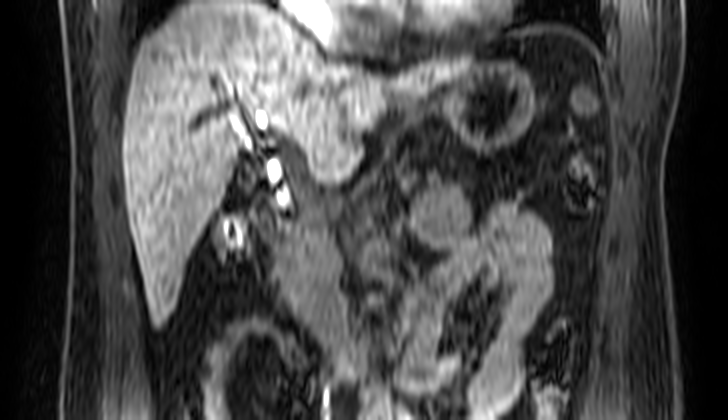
Preoperative liver MRI, hepatobiliary phase (gadoxetate), coronal reformat.
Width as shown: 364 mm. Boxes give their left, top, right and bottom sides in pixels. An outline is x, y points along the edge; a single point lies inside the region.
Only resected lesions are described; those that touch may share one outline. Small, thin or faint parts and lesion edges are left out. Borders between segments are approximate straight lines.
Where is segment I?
Outline (327, 104) (334, 104) (343, 113) (361, 145) (355, 170) (342, 183) (321, 183) (312, 174) (306, 153) (294, 134) (303, 120).
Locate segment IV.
Outline (301, 44) (310, 44) (323, 64) (321, 70) (317, 73) (315, 94) (309, 101) (307, 109) (309, 115) (307, 119) (304, 119) (302, 114) (304, 93) (302, 90) (302, 57) (300, 53) (304, 49) (300, 46).
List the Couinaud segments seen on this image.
Segments I, II, IV, V and VIII.
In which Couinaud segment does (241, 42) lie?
Segment VIII.
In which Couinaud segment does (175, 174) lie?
Segment V.